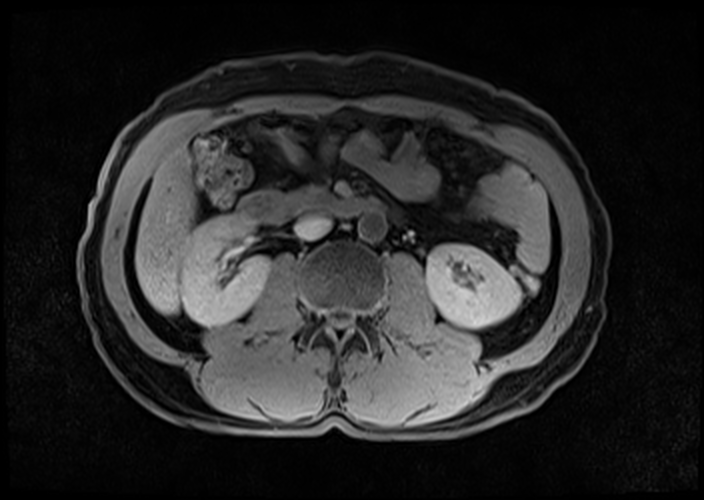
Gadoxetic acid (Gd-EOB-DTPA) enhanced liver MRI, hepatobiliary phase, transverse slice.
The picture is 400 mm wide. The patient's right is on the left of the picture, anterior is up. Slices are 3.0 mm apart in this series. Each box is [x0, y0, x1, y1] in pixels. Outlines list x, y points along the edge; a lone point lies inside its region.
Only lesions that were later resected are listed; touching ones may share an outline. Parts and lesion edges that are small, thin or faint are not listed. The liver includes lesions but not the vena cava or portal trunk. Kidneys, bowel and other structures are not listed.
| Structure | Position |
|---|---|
| liver | outline 182,146 191,158 193,209 177,262 177,307 173,311 160,311 140,285 136,248 154,176 162,162 |
| right paraspinal muscle group (erector spinae) | outline 276,336 291,340 296,350 311,348 327,352 329,365 317,409 297,415 274,415 266,413 248,395 245,399 257,409 242,411 216,403 204,391 200,370 210,358 240,346 261,346 |
| left paraspinal muscle group (erector spinae) | outline 380,338 390,346 399,342 420,354 461,356 473,364 477,385 467,399 437,415 420,417 422,410 434,405 430,403 391,421 358,417 346,405 344,366 354,352 371,352 379,360 |
No resected lesion lies on this slice.